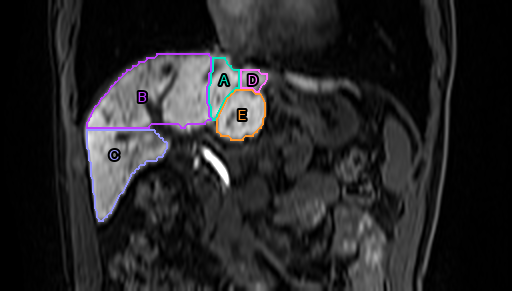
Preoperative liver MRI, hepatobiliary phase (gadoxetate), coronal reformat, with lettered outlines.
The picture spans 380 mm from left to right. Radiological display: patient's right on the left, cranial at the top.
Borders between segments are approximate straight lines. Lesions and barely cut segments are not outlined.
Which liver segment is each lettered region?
A: segment IV (left medial section)
B: segment VIII (right anterior section, superior)
C: segment V (right anterior section, inferior)
D: segment II (left lateral section, superior)
E: segment I (caudate lobe)